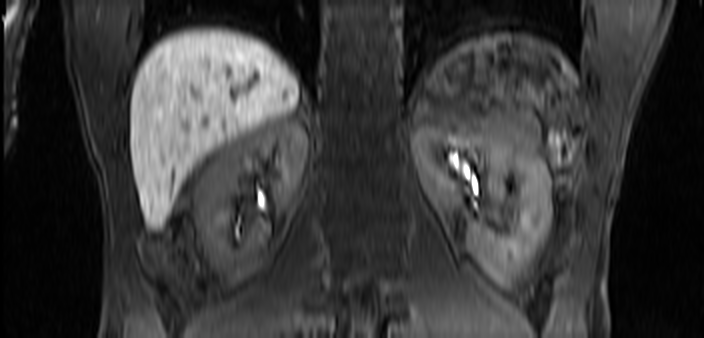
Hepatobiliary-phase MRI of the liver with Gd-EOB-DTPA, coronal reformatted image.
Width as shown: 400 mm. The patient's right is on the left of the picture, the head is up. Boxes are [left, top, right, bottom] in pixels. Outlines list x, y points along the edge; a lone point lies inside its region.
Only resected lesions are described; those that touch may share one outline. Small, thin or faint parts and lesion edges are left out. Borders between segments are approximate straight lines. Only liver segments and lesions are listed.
Segment VI (right posterior section, inferior): (161, 161). Segment VII (right posterior section, superior): (207, 81).
This slice passes through no resected lesion.